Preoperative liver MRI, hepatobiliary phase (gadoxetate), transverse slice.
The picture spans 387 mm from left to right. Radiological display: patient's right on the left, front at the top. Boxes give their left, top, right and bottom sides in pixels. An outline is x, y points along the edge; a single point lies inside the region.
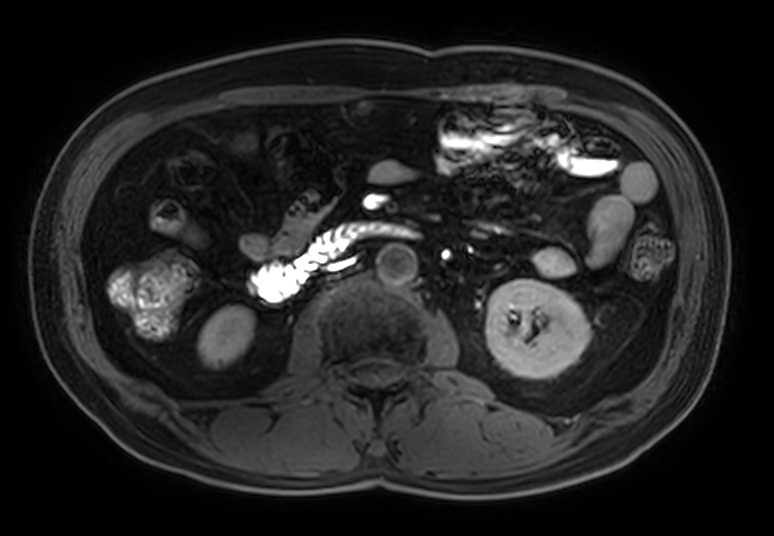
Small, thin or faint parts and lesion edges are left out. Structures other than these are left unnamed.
The right back muscle group (paraspinal) is seen at left=210, top=380, right=371, bottom=471. Left back muscle group (paraspinal): left=384, top=394, right=551, bottom=473.